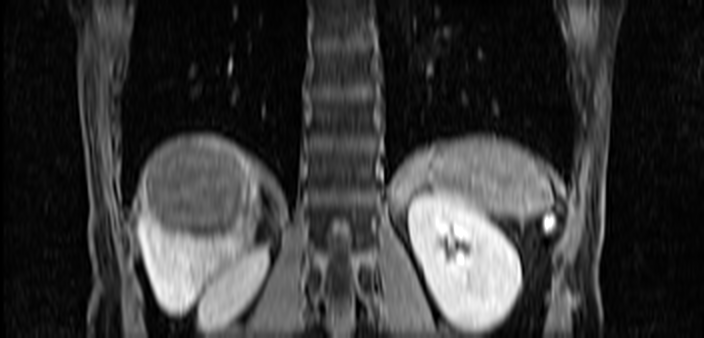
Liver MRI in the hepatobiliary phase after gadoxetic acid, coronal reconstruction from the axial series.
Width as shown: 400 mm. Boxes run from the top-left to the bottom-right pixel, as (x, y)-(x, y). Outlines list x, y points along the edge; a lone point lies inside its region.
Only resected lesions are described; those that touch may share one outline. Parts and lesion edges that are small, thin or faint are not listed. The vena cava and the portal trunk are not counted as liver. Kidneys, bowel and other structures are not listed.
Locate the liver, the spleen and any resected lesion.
Liver: (138, 137)-(259, 311). Spleen: (432, 137)-(547, 216). The hepatic lesion occupies (142, 137)-(255, 237), measuring 65 mm on this slice, hypointense to the surrounding liver.